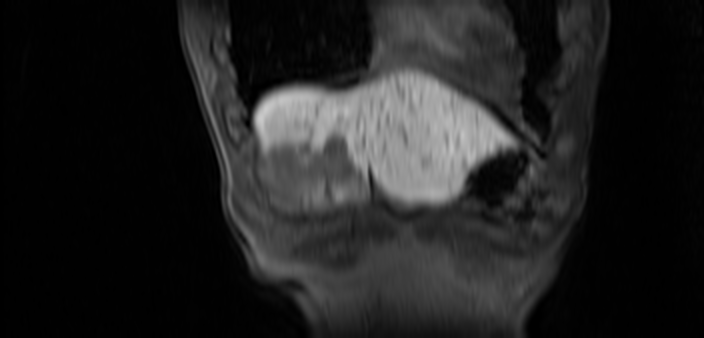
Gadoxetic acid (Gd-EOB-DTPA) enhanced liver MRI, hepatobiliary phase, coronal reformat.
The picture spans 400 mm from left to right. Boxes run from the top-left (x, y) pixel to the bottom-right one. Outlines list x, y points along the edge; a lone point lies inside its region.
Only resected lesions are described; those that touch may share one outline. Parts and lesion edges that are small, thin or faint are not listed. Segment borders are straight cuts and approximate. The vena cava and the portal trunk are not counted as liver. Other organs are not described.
Findings:
- Liver: outline 399,69 432,74 457,95 474,100 515,141 481,157 467,170 463,194 444,205 391,205 380,194 369,164 365,194 319,200 316,210 301,210 298,200 270,194 260,172 264,138 254,125 267,95 294,85 354,90
- Liver lesion: outline 331,127 345,128 347,151 359,159 359,178 348,184 301,184 297,194 270,194 274,186 266,180 272,175 262,167 272,157 270,149 285,137 302,137 311,148 322,148; lying in segment 4; measuring 57 mm on this slice; darker than the surrounding parenchyma